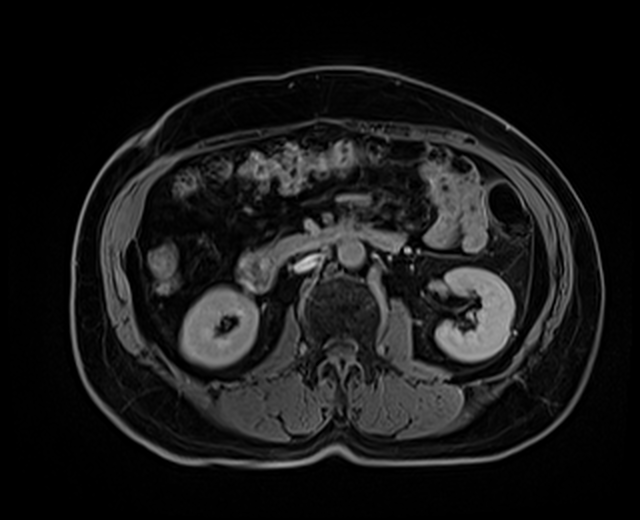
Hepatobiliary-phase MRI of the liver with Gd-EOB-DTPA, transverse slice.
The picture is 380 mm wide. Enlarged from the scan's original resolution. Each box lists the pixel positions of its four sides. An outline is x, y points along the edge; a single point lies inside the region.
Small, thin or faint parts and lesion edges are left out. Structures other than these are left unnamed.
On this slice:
- Right paraspinal muscle group (erector spinae): left=218, top=376, right=335, bottom=439
- Left paraspinal muscle group (erector spinae): left=350, top=378, right=463, bottom=439